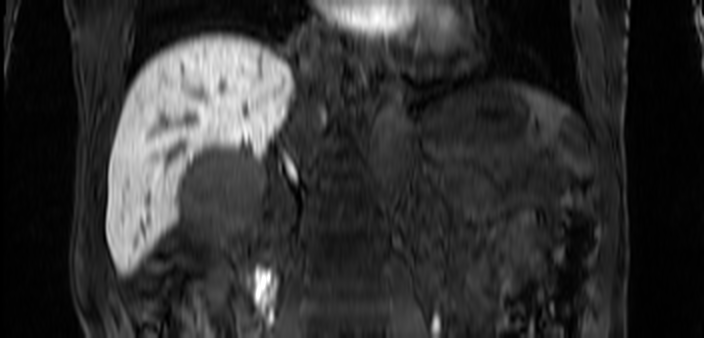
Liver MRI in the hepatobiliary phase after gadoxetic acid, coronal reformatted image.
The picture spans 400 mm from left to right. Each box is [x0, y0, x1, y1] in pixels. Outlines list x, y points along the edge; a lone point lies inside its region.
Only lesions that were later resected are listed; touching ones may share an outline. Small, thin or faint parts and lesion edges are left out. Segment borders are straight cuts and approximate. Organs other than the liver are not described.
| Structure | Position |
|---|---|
| segment V | [106, 142, 269, 274] |
| segment VIII | [114, 26, 291, 142] |
| hepatic lesion | [178, 143, 269, 237]; lying in segment V; longest diameter 57 mm here; darker than the surrounding parenchyma |